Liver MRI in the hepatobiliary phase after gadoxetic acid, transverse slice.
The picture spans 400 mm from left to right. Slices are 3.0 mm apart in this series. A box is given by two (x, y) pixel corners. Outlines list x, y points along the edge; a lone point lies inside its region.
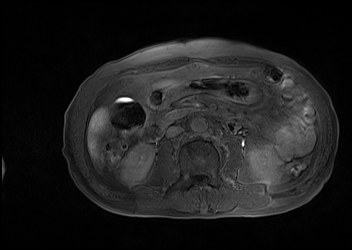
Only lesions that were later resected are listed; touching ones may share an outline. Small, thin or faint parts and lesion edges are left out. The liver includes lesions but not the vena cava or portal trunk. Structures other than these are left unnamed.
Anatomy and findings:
- Liver: outline (101, 106) (103, 108) (106, 109) (108, 120) (104, 125) (104, 126) (95, 134) (95, 137) (93, 141) (93, 147) (91, 148) (89, 146) (89, 135) (90, 134) (89, 127) (96, 110) and point (162, 83)
- Right paraspinal muscle group (erector spinae): (172, 201)
- Left paraspinal muscle group (erector spinae): (227, 199)
No resected lesion lies on this slice.